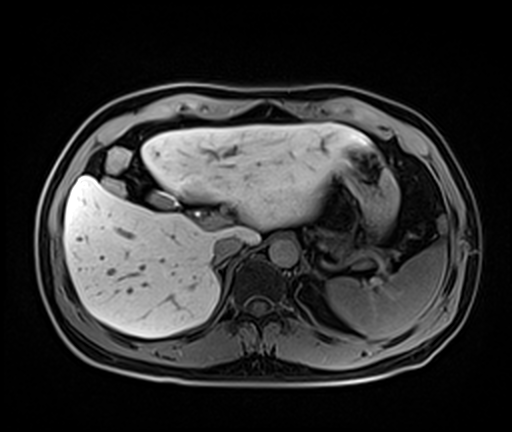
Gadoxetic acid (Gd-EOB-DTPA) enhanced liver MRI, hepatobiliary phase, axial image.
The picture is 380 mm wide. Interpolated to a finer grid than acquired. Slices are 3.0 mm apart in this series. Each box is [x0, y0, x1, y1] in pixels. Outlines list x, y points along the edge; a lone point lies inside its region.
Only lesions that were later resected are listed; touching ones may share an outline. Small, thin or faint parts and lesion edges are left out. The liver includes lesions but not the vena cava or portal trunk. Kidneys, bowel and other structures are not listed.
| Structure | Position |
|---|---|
| liver | outline 298,124 341,126 377,147 347,152 313,217 258,229 261,245 248,247 235,235 216,239 211,267 219,293 201,321 142,337 106,327 78,299 64,257 64,210 78,178 93,178 120,202 183,214 204,230 237,228 242,222 213,199 174,199 138,146 172,126 |
| spleen | outline 438,238 443,238 447,246 445,273 431,305 415,323 403,331 366,337 332,313 326,297 332,280 347,278 362,290 377,288 378,284 395,278 408,260 431,248 and outline 440,214 445,214 447,216 447,231 443,235 438,233 438,216 |
No lesion that was later resected is cut by this slice.